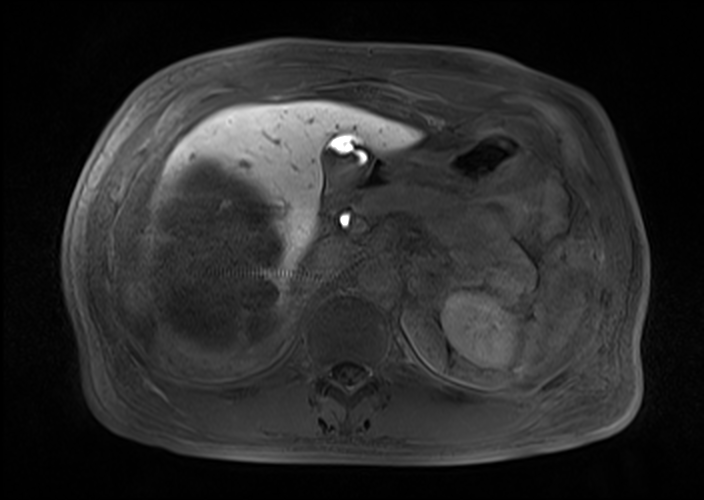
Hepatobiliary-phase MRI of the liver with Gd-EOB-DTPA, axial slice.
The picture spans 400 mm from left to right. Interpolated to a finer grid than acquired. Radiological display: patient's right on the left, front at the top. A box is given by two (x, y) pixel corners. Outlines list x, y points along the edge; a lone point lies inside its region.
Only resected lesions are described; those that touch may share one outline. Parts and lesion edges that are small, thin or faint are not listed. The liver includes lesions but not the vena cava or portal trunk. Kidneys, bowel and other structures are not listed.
Anatomy and findings:
- Liver: outline (298, 100) (339, 102) (367, 110) (380, 118) (409, 124) (423, 137) (397, 151) (374, 151) (353, 131) (330, 135) (319, 150) (323, 189) (315, 239) (289, 274) (285, 294) (289, 327) (283, 343) (265, 361) (241, 373) (207, 377) (174, 373) (148, 353) (134, 325) (136, 244) (152, 188) (174, 146) (200, 120) (238, 104) (291, 104)
- Spleen: outline (570, 308) (579, 308) (581, 315) (575, 327) (571, 330) (567, 345) (565, 347) (552, 347) (550, 340) (554, 333) (554, 324) (559, 324)
- Right back muscle group (paraspinal): (166, 384)-(347, 441)
- Left back muscle group (paraspinal): (352, 382)-(531, 443)
- Hepatic lesion: (146, 152)-(287, 369); measuring 126 mm on this slice; hypointense relative to the liver